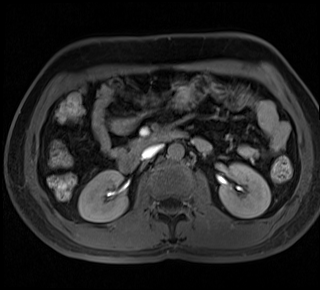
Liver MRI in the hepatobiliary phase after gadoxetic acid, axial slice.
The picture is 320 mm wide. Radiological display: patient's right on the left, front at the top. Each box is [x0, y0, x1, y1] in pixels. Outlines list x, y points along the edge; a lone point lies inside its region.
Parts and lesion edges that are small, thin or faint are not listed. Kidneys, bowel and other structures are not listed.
The right paraspinal musculature lies at outline 140,219 151,220 166,225 169,231 168,239 161,239 156,244 145,248 109,249 95,246 80,239 75,234 77,227 117,231 128,223. The left paraspinal musculature occupies outline 197,215 208,215 228,222 239,229 265,223 268,229 266,234 251,246 215,249 184,245 183,241 188,237 179,239 176,226 183,220 190,222.